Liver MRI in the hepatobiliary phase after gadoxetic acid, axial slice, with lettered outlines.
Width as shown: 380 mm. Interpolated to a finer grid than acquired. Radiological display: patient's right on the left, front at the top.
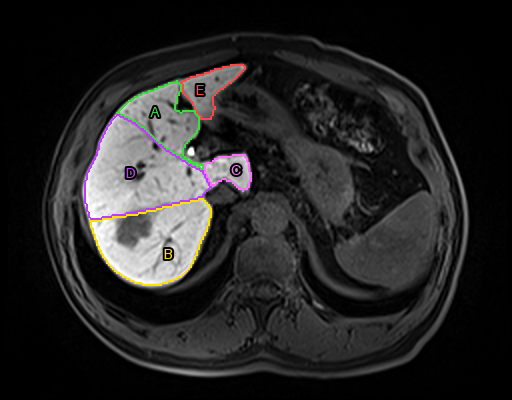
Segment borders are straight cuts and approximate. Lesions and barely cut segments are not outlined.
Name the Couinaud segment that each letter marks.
A: segment IV
B: segment VII
C: segment I
D: segment VIII
E: segment III